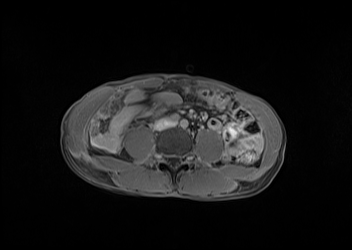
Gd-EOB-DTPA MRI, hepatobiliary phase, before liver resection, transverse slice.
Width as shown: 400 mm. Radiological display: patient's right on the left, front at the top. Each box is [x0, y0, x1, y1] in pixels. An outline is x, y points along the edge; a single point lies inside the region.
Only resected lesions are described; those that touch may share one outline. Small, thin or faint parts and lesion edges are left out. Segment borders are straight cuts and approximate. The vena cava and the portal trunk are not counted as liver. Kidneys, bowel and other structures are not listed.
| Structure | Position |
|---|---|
| liver | (159, 112) |